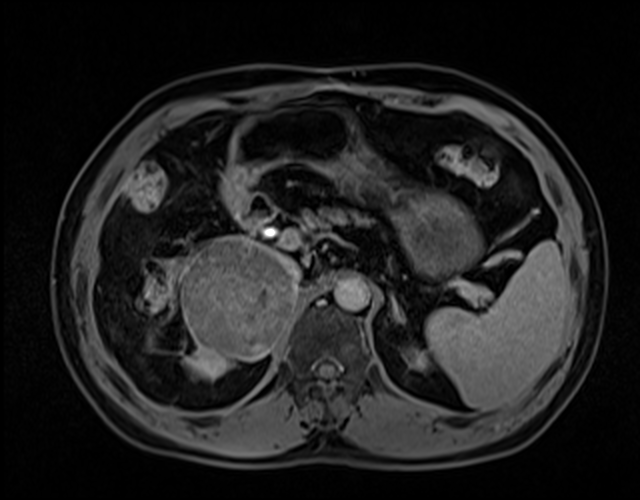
Gadoxetic acid (Gd-EOB-DTPA) enhanced liver MRI, hepatobiliary phase, transverse slice.
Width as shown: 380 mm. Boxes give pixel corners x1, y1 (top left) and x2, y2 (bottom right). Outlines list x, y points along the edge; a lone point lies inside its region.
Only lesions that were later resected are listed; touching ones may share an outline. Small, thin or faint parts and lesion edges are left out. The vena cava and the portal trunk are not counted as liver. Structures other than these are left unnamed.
The spleen lies at outline 546,242 555,244 565,276 565,321 559,339 541,371 511,399 493,405 470,403 434,353 428,335 430,320 440,312 461,312 472,318 489,314 532,252. The lesion is seen at outline 222,240 239,240 273,254 285,266 293,284 295,305 291,319 269,349 253,357 204,347 184,315 184,276 192,258, measuring 72 mm on this slice.